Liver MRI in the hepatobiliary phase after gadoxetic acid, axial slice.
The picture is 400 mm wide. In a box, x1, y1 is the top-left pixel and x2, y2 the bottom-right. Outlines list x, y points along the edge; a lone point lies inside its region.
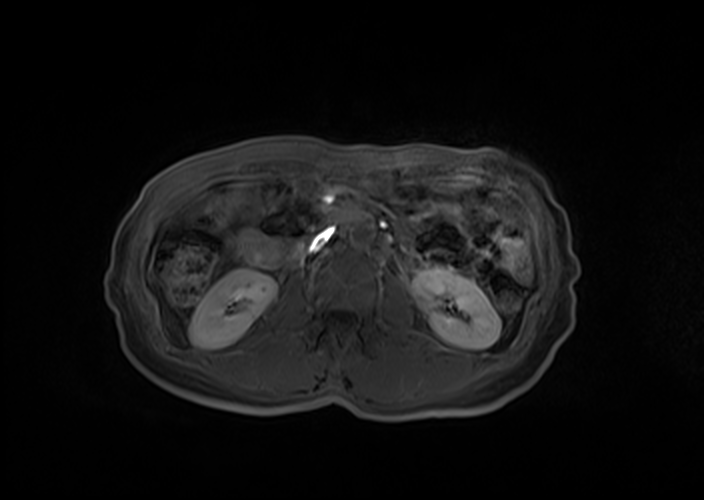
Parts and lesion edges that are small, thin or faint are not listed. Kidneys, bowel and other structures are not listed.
The right paraspinal muscle group lies at (286, 364). The left paraspinal muscle group is seen at (392, 373).